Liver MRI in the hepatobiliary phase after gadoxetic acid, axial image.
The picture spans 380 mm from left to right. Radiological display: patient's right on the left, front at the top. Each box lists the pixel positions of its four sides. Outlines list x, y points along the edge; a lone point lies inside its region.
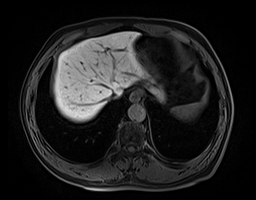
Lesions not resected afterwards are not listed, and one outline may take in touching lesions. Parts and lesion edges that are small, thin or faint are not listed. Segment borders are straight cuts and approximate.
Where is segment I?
Outline (115, 88) (122, 88) (123, 89) (122, 90) (122, 92) (121, 93) (121, 94) (118, 97) (117, 97) (116, 98) (114, 98) (114, 97) (117, 95) (115, 93) (115, 92) (114, 91) (114, 89).
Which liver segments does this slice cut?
Segments I, II, IV, VII and VIII.
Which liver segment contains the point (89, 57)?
Segment IV.
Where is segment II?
Outline (124, 31) (140, 33) (140, 34) (132, 41) (132, 50) (138, 63) (152, 77) (154, 81) (151, 81) (148, 78) (143, 78) (123, 88) (113, 88) (107, 56) (101, 37) and outline (150, 87) (155, 87) (156, 88) (160, 88) (162, 90) (162, 91) (163, 92) (163, 99) (162, 100) (159, 99) (158, 98) (158, 97) (153, 92) (152, 92) (150, 90).